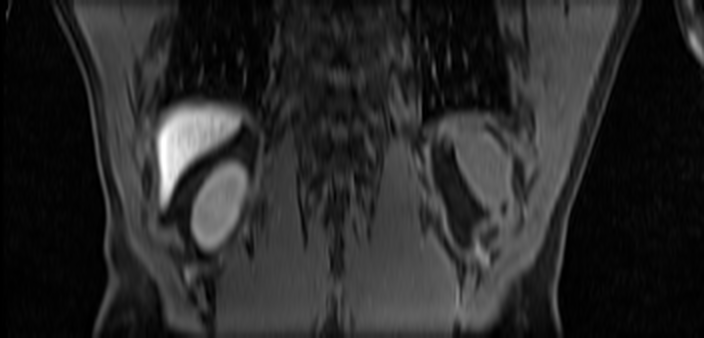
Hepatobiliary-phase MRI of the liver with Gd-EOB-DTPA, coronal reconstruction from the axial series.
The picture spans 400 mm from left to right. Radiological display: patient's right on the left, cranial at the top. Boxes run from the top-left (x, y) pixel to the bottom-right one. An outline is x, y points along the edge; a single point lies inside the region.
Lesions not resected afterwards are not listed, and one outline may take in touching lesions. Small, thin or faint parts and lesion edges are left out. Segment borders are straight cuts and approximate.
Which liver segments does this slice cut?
Segments VI and VII.
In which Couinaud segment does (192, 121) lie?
Segment VII (right posterior section, superior).
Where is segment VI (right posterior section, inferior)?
Outline 156,137 224,137 225,141 222,147 213,147 210,152 197,157 194,163 189,163 175,180 171,199 166,205 159,205 160,159 154,146.